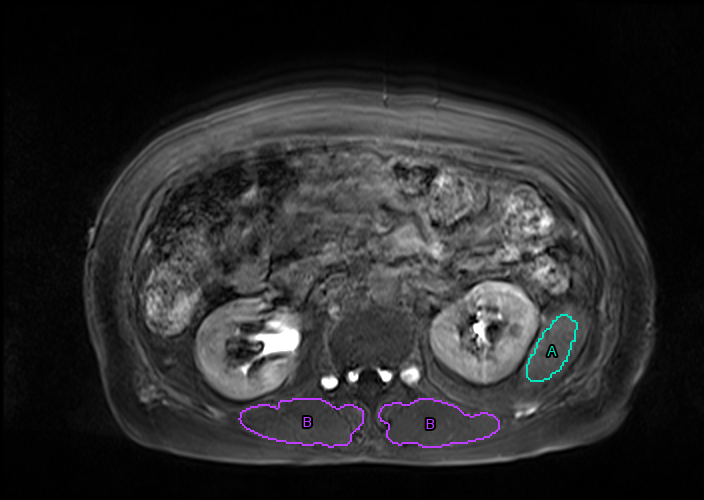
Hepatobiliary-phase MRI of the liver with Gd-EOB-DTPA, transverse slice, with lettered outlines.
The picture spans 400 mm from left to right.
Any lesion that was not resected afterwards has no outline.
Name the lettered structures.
A: spleen
B: paraspinal muscle group